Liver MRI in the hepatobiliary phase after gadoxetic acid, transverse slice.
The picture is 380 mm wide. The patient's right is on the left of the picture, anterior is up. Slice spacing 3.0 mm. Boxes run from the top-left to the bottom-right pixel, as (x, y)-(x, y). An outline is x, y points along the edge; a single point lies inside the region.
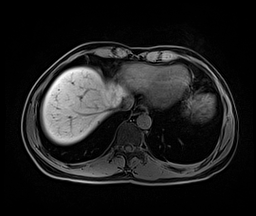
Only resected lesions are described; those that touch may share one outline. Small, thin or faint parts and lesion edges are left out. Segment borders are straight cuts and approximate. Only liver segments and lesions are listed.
{"segment 2": "outline (118, 85) (120, 87) (120, 88) (121, 89) (121, 91) (122, 92) (122, 98) (121, 99) (121, 101) (120, 102) (120, 103) (119, 104) (119, 99) (118, 98)", "segment 4": "outline (74, 67) (81, 67) (92, 70) (99, 76) (101, 82) (105, 85) (110, 82) (116, 83) (118, 103) (72, 71) (70, 68)", "segment 7": "outline (75, 116) (104, 116) (104, 117) (101, 122) (96, 126) (86, 137) (70, 145) (59, 145) (46, 134) (43, 124) (43, 119)", "segment 8": "outline (66, 70) (70, 70) (79, 76) (92, 86) (115, 101) (118, 105) (111, 107) (104, 115) (75, 115) (43, 118) (44, 101) (47, 92) (47, 88) (59, 74)"}